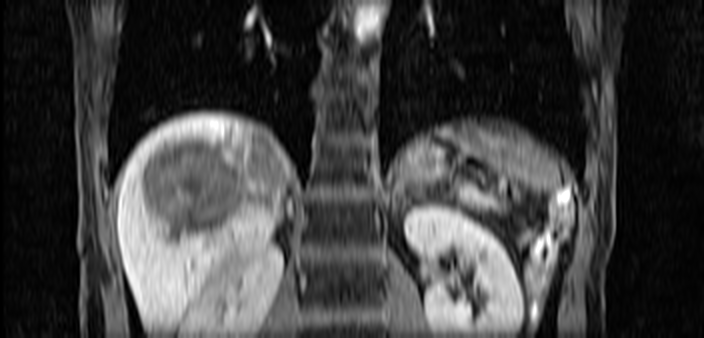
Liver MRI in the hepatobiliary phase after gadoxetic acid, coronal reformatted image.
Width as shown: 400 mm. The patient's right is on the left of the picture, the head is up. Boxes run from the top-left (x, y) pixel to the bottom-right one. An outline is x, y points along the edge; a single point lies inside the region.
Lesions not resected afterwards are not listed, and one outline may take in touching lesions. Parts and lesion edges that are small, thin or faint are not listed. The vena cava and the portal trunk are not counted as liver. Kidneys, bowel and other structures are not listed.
The liver occupies (118, 116) to (287, 337). Spleen: outline 465,132 473,137 481,132 526,137 529,143 545,149 547,162 561,183 552,189 544,184 523,184 512,173 485,163 480,143 465,142. The liver lesion occupies (140, 127) to (287, 242), 86 mm across on this slice, darker than the surrounding parenchyma.